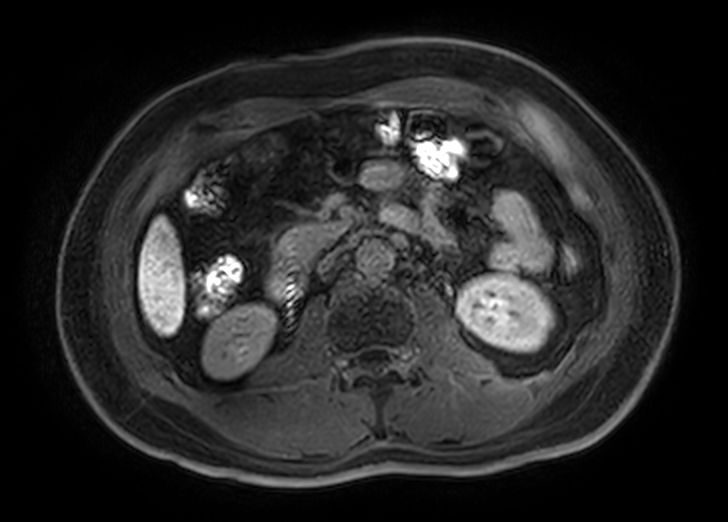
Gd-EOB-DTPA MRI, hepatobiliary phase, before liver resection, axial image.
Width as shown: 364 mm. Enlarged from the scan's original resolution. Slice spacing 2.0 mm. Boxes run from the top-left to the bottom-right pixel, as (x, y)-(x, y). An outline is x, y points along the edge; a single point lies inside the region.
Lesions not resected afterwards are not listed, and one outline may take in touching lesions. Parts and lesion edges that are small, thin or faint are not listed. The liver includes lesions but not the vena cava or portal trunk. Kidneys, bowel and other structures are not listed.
{"liver": "(140, 218)-(183, 333)", "right paraspinal musculature": "(216, 374)-(369, 457)", "left paraspinal musculature": "(384, 380)-(531, 443)"}
This slice passes through no resected lesion.